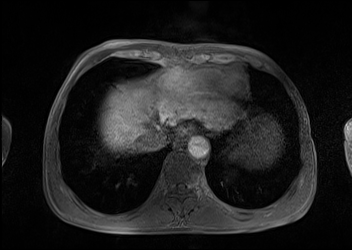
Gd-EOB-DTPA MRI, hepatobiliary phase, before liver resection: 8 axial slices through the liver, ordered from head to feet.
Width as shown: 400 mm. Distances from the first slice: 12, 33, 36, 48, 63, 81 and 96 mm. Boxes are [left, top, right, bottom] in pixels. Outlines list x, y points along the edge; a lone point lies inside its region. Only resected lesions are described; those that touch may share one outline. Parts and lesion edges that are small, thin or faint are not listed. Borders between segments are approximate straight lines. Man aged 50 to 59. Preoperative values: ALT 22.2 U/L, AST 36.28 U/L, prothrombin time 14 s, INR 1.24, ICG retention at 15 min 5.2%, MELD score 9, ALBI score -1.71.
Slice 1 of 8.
Cuts S2, S4 and S8.
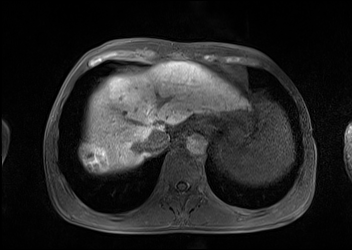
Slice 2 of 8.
Cuts S1, S2, S4, S7 and S8. Hepatic lesion at [77, 142, 108, 173], in S8 with extension into S7, measuring 44 mm on this slice.
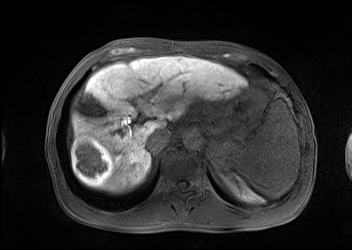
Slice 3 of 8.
Cuts S1, S3, S4, S7 and S8. Hepatic lesion at [71, 133, 112, 186], lying in S7 and S8, measuring 64 mm on this slice.
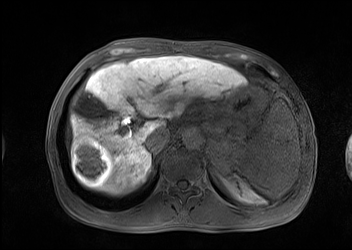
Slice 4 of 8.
Cuts S1, S3, S4, S7 and S8. Hepatic lesion at [70, 133, 112, 187], in S7 and S8, measuring 64 mm on this slice.
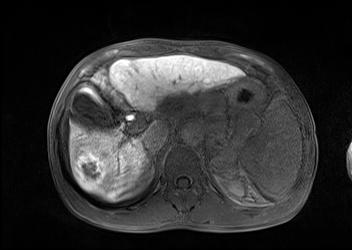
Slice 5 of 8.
Cuts S3, S4, S5 and S6. Hepatic lesion at [71, 146, 105, 191], located in S6, extending into S5, longest diameter 53 mm here.
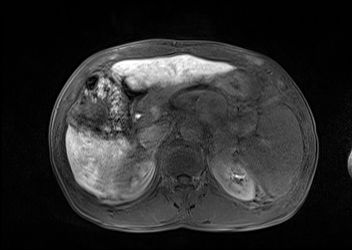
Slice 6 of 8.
Cuts S3, S5 and S6.
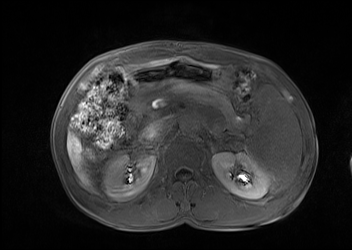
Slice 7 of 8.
Cuts the liver.
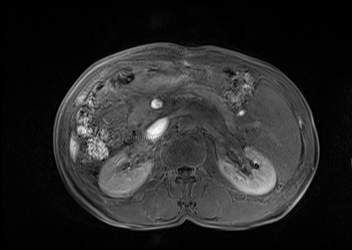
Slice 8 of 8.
Cuts the liver.
Impression: hepatic lesion in S6, S7 and S8, up to 64 mm across; later resected. Pathology after resection: hepatocellular carcinoma. Non-tumoral liver on pathology: fibrosis or cirrhosis.
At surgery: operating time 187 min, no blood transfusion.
Outcome: no grade B/C post-hepatectomy liver failure.